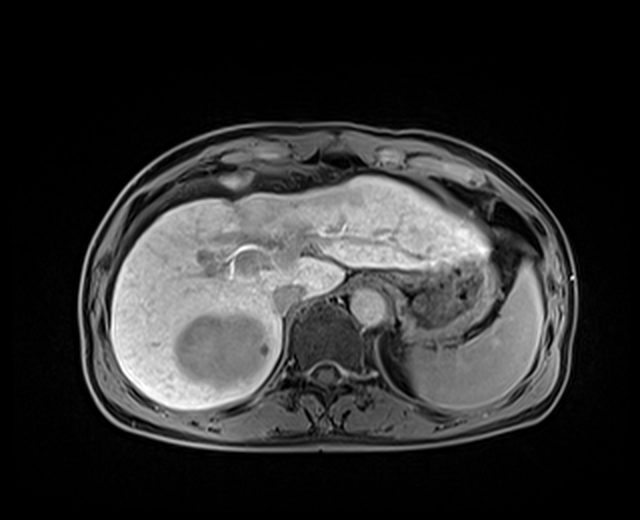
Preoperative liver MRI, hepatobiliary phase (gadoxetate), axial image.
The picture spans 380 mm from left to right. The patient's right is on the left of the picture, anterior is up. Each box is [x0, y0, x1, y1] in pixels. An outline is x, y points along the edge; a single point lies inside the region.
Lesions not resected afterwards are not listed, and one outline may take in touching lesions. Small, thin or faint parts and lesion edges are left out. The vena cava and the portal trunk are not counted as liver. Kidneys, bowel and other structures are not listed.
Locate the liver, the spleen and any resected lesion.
The liver occupies outline 348,176 387,176 423,192 475,226 489,240 489,255 427,269 338,263 345,279 315,297 306,297 297,283 276,287 281,351 255,391 193,411 166,407 142,393 124,373 110,341 114,280 142,232 178,204 189,206 204,198 235,202 256,192 293,196 331,188. Spleen: outline 526,264 537,288 539,333 531,359 515,383 503,395 469,407 438,403 422,395 410,373 412,348 453,352 485,336 502,317 502,306. Hepatic lesion 1 lies at outline 232,312 253,318 267,332 273,344 267,367 247,385 231,391 200,389 195,383 188,383 172,359 172,346 180,328 204,314 219,316, measuring 61 mm on this slice, hypointense to the surrounding liver. Hepatic lesion 2: outline 352,192 361,194 363,196 363,203 359,207 352,207 351,205 348,205 348,202 346,201 348,194 351,194, longest diameter 11 mm here.